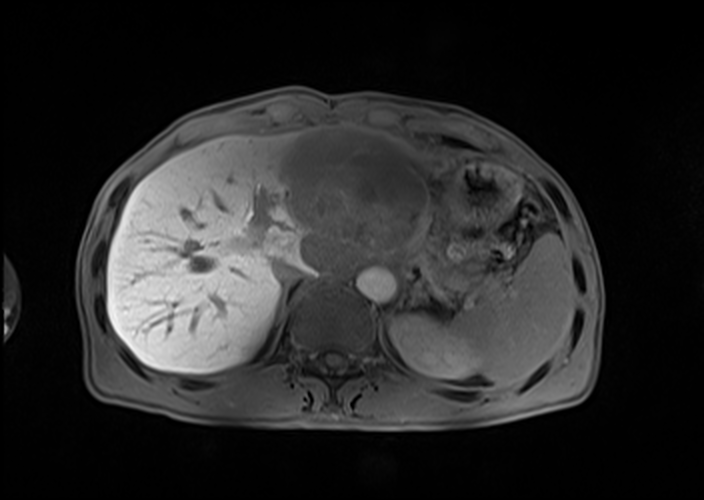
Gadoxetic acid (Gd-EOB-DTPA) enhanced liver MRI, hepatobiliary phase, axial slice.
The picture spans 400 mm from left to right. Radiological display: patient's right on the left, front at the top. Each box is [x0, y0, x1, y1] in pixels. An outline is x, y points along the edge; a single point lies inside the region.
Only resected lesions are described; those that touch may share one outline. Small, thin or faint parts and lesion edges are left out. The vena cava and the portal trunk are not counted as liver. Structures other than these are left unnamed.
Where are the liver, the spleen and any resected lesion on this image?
The liver occupies outline 322,124 361,124 409,148 431,186 431,223 425,235 405,255 364,265 345,277 310,275 278,255 275,313 267,333 247,357 211,373 164,371 142,363 116,335 108,315 110,244 138,182 166,160 220,136 295,132 321,128. The spleen lies at outline 546,234 561,240 563,269 571,282 569,321 555,345 527,369 492,377 464,335 462,322 468,316 491,312 514,289 534,242. The focal liver lesion occupies outline 322,124 361,124 409,148 421,162 431,186 431,205 417,243 405,255 364,265 345,277 320,277 304,265 298,255 304,238 284,205 288,188 278,175 278,166 304,132, longest diameter 90 mm here, hypointense relative to the liver.